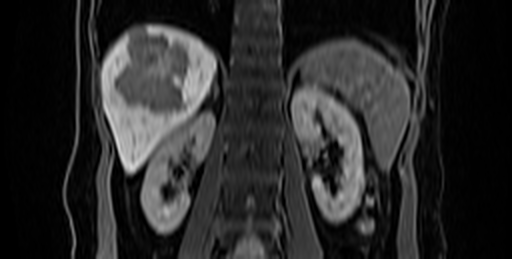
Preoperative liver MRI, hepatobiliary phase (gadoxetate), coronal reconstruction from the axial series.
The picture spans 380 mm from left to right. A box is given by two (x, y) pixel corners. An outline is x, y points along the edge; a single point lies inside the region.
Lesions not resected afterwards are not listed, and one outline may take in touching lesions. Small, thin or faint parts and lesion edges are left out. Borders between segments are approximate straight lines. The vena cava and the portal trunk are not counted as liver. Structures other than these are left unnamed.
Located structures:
- Liver: (102, 24)-(215, 173)
- Spleen: outline (333, 40) (358, 40) (367, 49) (373, 49) (407, 86) (405, 120) (386, 169) (376, 156) (366, 110) (358, 98) (352, 92) (343, 92) (346, 86) (336, 76) (332, 80) (302, 79) (306, 61) (314, 49) (322, 49)
- Hepatic lesion: (114, 24)-(191, 112); in segments VI and VII; measuring 77 mm on this slice; hypointense relative to the liver